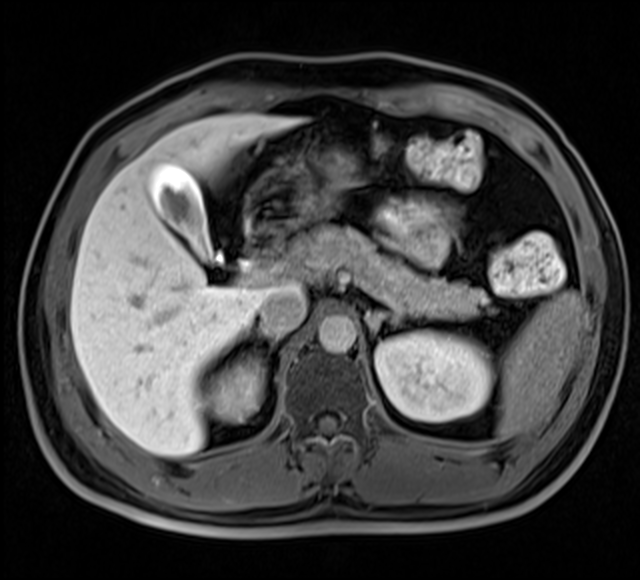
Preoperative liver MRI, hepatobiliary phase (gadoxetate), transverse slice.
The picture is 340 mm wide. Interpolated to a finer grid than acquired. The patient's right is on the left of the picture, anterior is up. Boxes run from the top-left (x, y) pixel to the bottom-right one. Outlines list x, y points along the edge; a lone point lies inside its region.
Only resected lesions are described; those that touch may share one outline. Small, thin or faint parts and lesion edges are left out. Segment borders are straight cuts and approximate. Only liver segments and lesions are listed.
Segment III (left lateral section, inferior) lies at outline 242,114 299,118 299,123 273,133 262,133 249,141 242,141 238,137 234,124 230,121 230,116 241,116. Segment IV (left medial section) lies at outline 216,116 229,116 237,137 243,143 234,147 211,171 194,171 173,159 152,159 145,164 143,171 134,165 138,158 170,132 186,124. Segment V (right anterior section, inferior) lies at outline 130,164 143,172 145,193 157,219 201,268 210,286 263,292 263,301 251,317 72,309 74,272 86,222 106,186. Segment VI (right posterior section, inferior) lies at outline 72,310 251,318 195,372 193,401 201,428 197,449 181,455 154,453 130,439 106,415 76,353.
No lesion that was later resected is cut by this slice.